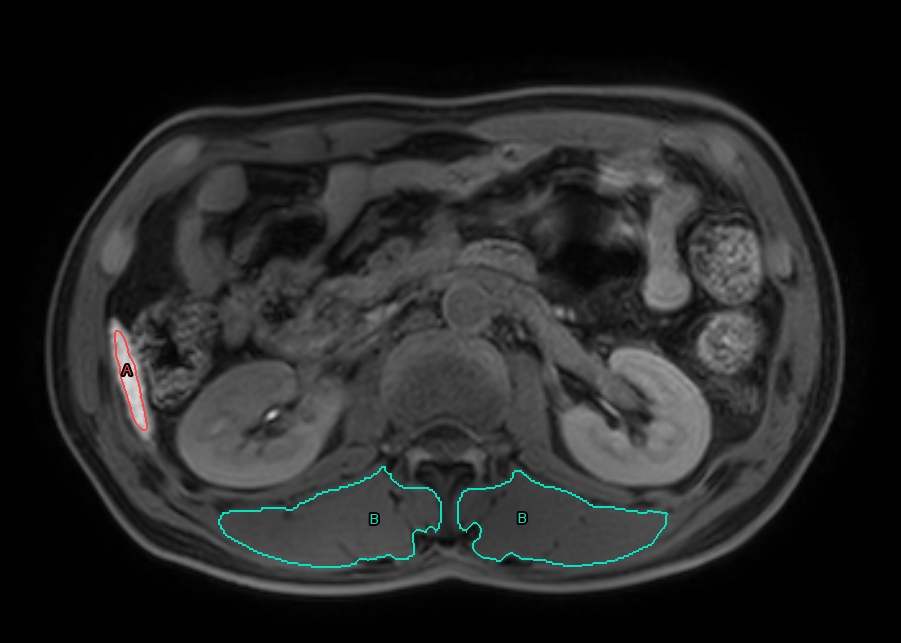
Gadoxetic acid (Gd-EOB-DTPA) enhanced liver MRI, hepatobiliary phase, axial image, with regions outlined and lettered.
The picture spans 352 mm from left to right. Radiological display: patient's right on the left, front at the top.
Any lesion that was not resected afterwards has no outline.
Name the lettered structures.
A: liver
B: paraspinal musculature